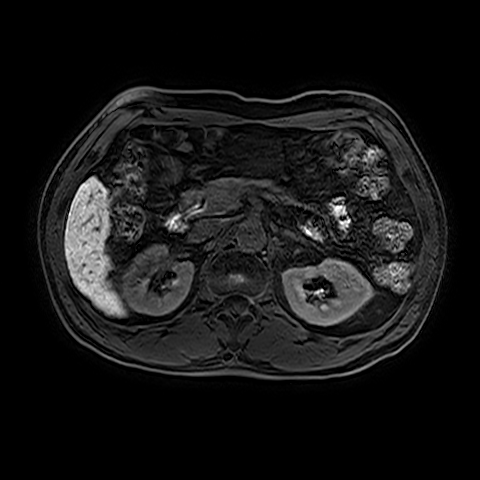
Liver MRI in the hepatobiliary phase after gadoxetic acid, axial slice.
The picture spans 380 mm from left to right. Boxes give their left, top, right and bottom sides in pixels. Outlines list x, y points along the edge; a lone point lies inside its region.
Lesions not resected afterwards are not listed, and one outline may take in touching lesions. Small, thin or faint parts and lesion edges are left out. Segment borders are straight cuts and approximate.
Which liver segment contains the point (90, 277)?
Couinaud segment VI.
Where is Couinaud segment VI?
Outline (104, 259) (107, 259) (109, 264) (105, 280) (121, 304) (124, 311) (122, 315) (110, 314) (99, 308) (79, 289) (68, 267) (68, 263).
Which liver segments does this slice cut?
Couinaud segments V and VI.
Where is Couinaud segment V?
left=65, top=177, right=107, bottom=262.